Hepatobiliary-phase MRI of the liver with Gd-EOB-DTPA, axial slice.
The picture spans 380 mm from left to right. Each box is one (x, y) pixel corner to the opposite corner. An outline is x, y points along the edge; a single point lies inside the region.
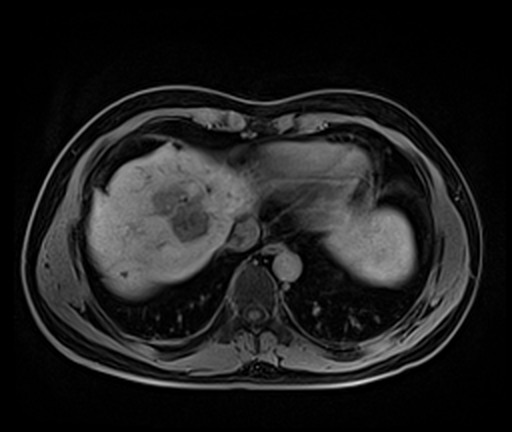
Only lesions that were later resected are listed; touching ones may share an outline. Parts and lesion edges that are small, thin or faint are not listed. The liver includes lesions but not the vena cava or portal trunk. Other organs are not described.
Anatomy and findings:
- Liver: outline 160,150 197,150 211,156 245,184 253,196 253,205 243,215 231,214 233,223 225,239 213,242 211,257 193,277 162,283 153,295 147,297 122,297 98,275 84,237 94,197 92,184 105,190 116,170 138,158 149,158 and outline 372,210 393,210 401,214 413,230 415,267 403,281 395,285 376,285 360,277 324,247 324,240 330,232 341,230 348,220 359,218
- Focal liver lesion: outline 172,184 177,184 185,190 187,197 203,206 209,214 209,231 203,237 193,241 180,241 172,233 168,218 156,209 152,194; longest diameter 50 mm here; hypointense relative to the liver